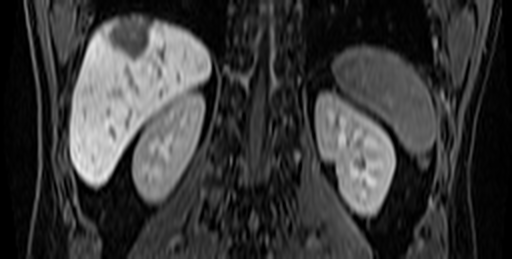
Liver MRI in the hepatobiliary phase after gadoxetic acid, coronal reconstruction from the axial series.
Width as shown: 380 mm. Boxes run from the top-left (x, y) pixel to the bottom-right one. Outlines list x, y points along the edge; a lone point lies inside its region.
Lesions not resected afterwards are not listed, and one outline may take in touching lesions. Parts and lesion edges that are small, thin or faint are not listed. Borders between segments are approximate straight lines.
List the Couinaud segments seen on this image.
Segments 6 and 7.
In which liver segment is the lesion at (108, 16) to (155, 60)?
Segment 7.
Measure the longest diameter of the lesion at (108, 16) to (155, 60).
About 38 mm.
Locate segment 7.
Outline 115,16 150,16 160,24 176,24 178,28 184,28 207,49 211,65 209,75 80,76 80,69 94,33.
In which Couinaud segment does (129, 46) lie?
Segment 7.
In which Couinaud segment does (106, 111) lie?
Segment 6.
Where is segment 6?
Outline 80,77 205,79 194,88 189,88 180,96 169,100 167,104 163,104 151,116 147,116 121,150 109,176 100,185 91,185 78,172 70,152 72,98.